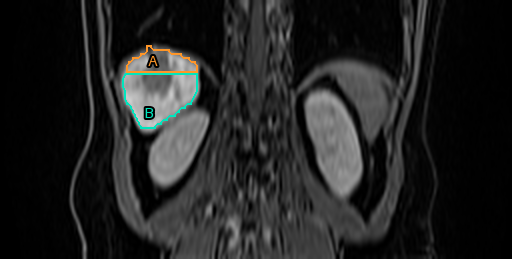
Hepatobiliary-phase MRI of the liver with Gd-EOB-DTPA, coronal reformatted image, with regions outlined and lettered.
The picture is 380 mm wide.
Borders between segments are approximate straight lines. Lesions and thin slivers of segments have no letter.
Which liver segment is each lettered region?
A: segment VII (right posterior section, superior)
B: segment VI (right posterior section, inferior)